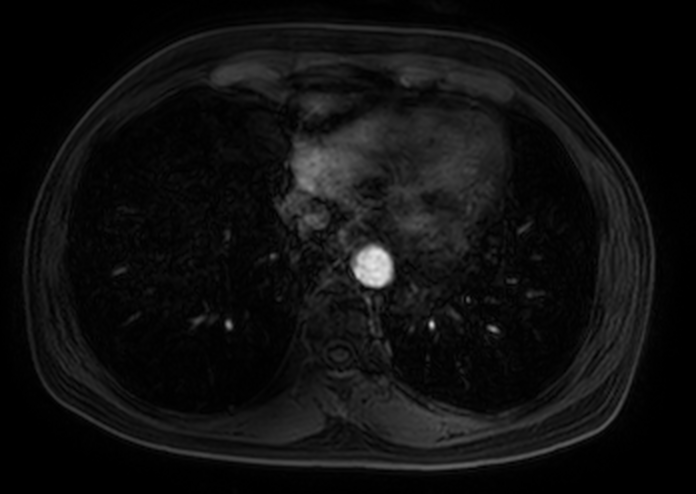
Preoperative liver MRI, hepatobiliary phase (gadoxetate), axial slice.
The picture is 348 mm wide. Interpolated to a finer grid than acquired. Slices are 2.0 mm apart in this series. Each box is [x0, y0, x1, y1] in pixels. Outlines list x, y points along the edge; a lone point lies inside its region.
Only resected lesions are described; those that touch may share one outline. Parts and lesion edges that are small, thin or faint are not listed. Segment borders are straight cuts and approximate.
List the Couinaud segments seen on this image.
Segment 2.